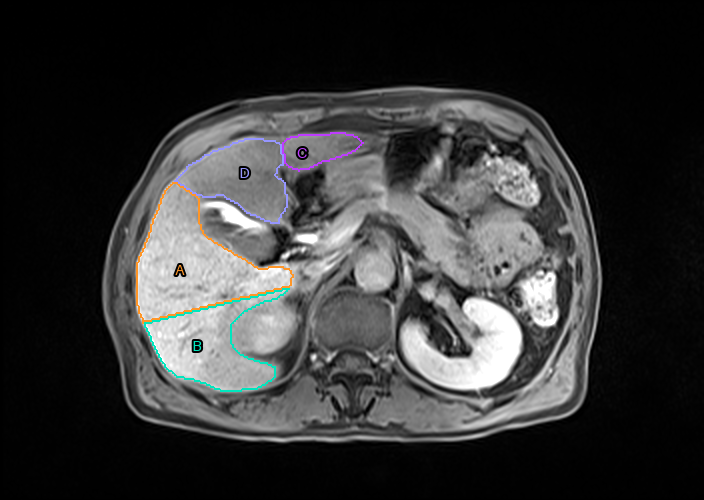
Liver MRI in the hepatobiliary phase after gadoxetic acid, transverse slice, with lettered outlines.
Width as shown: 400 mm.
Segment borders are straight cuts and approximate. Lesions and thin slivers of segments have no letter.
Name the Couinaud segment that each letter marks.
A: segment V
B: segment VI
C: segment III
D: segment IV